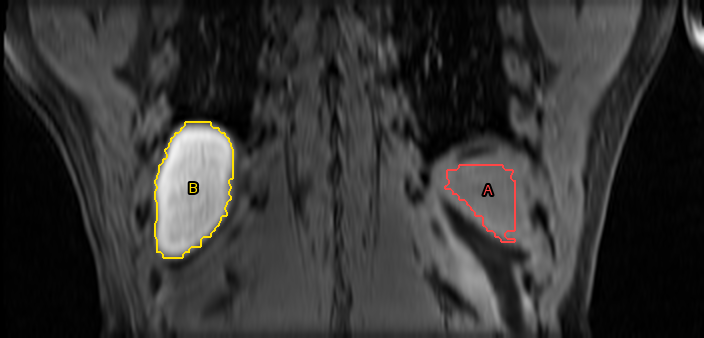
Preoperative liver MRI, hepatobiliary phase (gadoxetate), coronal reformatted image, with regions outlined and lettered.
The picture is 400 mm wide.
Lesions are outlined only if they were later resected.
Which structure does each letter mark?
A: spleen
B: liver